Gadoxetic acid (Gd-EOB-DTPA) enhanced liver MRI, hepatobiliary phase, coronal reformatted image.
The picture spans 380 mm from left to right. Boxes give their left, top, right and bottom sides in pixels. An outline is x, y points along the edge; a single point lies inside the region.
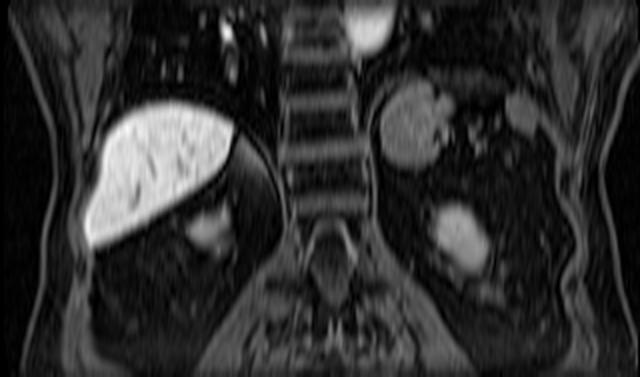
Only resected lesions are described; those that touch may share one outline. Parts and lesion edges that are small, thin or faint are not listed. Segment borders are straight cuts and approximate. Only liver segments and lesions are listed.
S6 occupies left=84, top=153, right=225, bottom=246. S7 lies at left=106, top=106, right=233, bottom=153.